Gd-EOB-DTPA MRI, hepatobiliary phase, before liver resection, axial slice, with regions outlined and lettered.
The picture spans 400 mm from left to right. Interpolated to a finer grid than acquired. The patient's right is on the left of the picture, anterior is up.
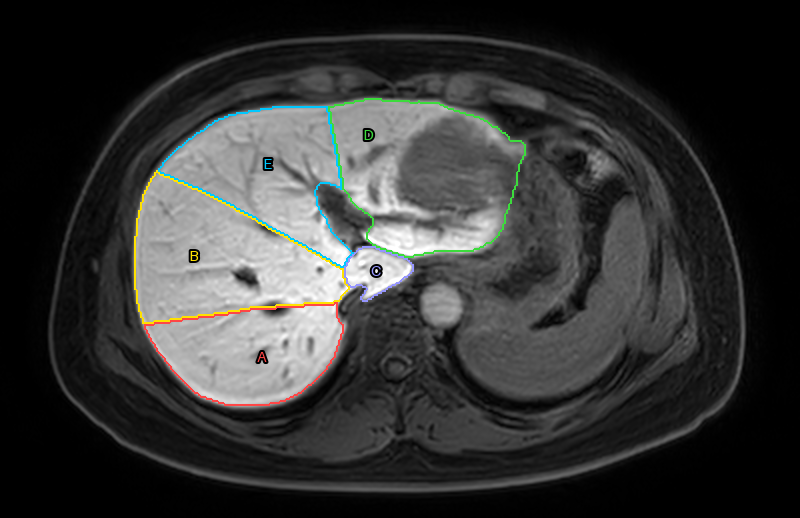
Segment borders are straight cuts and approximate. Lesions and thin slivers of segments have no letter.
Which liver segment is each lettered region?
A: segment VII
B: segment VIII
C: segment I
D: segment II
E: segment IV